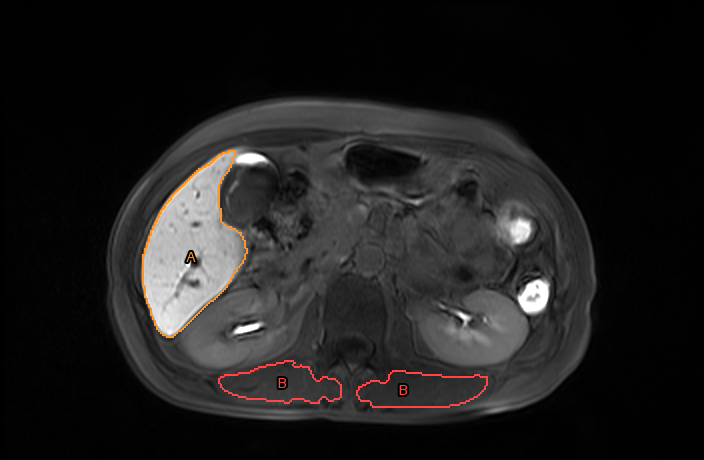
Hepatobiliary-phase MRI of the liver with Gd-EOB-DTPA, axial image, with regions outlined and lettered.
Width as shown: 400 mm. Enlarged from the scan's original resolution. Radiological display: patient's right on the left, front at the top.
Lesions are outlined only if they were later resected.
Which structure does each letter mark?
A: liver
B: paraspinal muscle group (erector spinae)